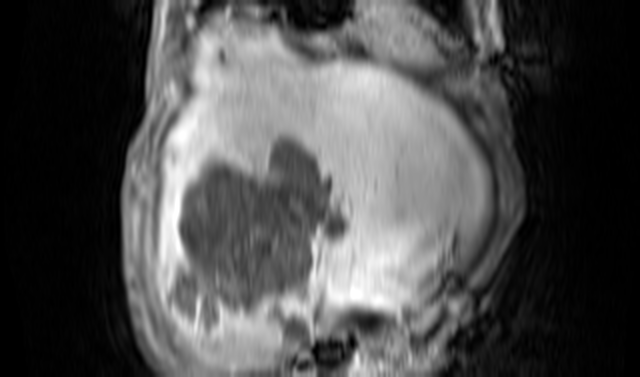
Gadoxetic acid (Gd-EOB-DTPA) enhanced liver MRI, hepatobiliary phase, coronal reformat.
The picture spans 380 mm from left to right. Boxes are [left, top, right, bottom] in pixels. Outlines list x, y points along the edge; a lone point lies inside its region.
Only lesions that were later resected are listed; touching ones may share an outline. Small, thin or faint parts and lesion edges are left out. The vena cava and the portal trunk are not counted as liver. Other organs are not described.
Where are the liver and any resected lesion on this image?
Liver: [154, 6, 491, 370]. The focal liver lesion is seen at [166, 130, 349, 341] and [202, 18, 275, 40] and [214, 47, 229, 64], 133 mm across on this slice (largest piece), hypointense to the surrounding liver.